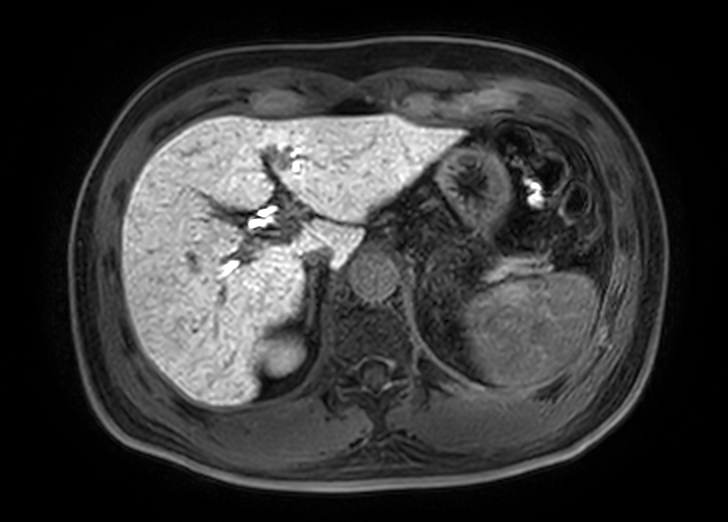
Gd-EOB-DTPA MRI, hepatobiliary phase, before liver resection, transverse slice.
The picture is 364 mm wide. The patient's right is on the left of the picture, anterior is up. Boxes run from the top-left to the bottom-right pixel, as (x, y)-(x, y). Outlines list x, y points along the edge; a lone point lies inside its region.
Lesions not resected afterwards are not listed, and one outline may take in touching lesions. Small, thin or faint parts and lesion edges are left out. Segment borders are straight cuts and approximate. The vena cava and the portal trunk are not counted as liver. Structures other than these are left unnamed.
{"liver": "outline (226, 116) (262, 122) (397, 116) (420, 128) (455, 130) (459, 135) (399, 189) (367, 208) (353, 224) (363, 230) (363, 237) (343, 265) (334, 267) (327, 249) (299, 254) (303, 274) (299, 299) (289, 315) (270, 323) (259, 338) (253, 395) (220, 405) (188, 395) (144, 351) (126, 301) (122, 226) (146, 164) (188, 128)", "spleen": "outline (562, 274) (585, 276) (595, 292) (595, 305) (591, 306) (595, 311) (591, 312) (585, 339) (559, 369) (543, 379) (494, 379) (484, 369) (482, 360) (472, 353) (470, 340) (466, 339) (466, 306) (500, 286) (541, 288) (544, 282)"}
No lesion that was later resected is cut by this slice.